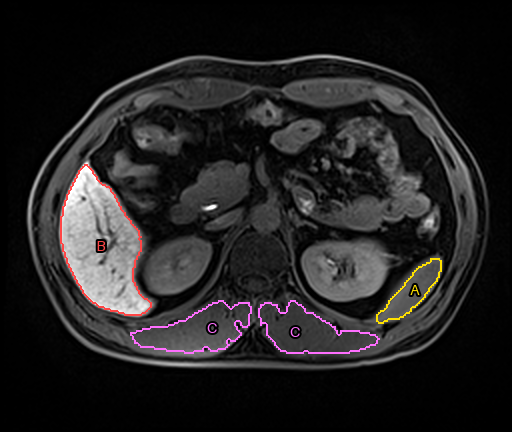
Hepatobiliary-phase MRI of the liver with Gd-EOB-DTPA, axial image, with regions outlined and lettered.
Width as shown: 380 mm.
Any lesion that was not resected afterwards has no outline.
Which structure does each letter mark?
A: spleen
B: liver
C: paraspinal muscle group (erector spinae)